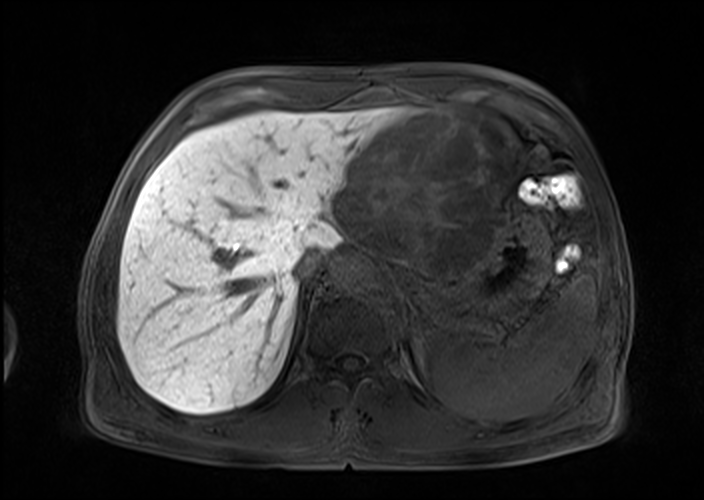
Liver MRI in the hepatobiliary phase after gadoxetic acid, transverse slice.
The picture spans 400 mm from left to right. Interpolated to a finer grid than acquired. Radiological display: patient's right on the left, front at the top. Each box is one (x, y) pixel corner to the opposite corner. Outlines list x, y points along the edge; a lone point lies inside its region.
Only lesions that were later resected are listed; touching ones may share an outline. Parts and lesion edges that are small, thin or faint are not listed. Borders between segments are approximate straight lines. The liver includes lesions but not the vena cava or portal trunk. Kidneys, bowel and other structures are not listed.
The liver occupies outline 396,104 447,106 469,122 485,148 495,210 489,257 453,279 432,279 395,259 362,253 345,239 329,251 304,245 289,272 295,299 287,349 257,397 198,415 150,395 120,351 116,300 122,232 158,162 190,132 238,114 345,112. The spleen is seen at outline 576,278 591,278 597,303 593,304 581,359 557,397 521,417 478,417 442,397 432,375 434,354 442,346 521,350 533,344 546,314. The liver lesion occupies outline 420,106 447,106 461,114 473,130 473,139 485,148 493,174 495,239 491,253 479,267 453,279 432,279 395,259 366,251 336,231 326,213 326,200 350,148 374,126, lying in segment II, measuring 100 mm on this slice, hypointense to the surrounding liver.